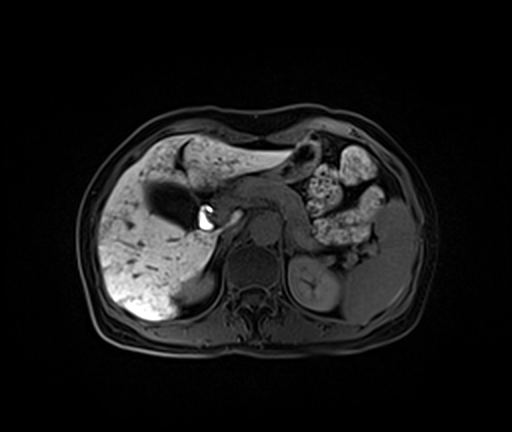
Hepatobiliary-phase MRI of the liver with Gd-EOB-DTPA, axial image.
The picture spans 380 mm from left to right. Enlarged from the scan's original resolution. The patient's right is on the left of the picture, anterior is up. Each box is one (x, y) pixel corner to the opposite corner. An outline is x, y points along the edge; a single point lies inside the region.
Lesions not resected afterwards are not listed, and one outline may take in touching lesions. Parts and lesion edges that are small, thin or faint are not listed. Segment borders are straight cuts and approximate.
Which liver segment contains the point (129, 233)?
Segment V.
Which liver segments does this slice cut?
Segments III, IV, V and VI.
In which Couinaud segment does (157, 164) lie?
Segment IV.
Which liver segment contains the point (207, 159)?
Segment III.
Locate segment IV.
Outline 176,136 191,136 189,141 184,141 175,150 171,164 171,169 181,174 183,181 152,179 140,187 122,177 124,172 139,162 150,148 162,140.